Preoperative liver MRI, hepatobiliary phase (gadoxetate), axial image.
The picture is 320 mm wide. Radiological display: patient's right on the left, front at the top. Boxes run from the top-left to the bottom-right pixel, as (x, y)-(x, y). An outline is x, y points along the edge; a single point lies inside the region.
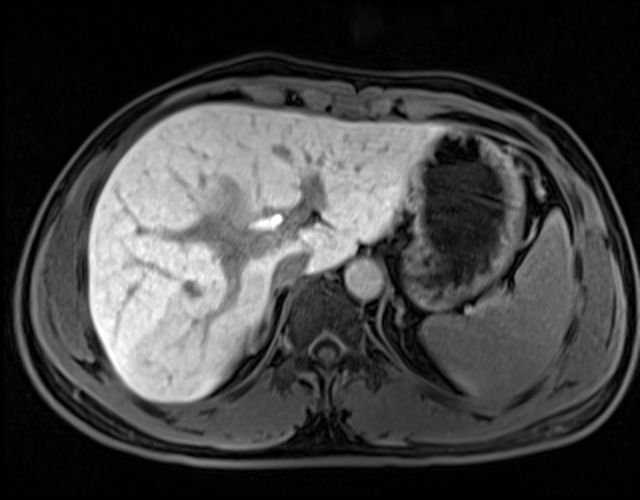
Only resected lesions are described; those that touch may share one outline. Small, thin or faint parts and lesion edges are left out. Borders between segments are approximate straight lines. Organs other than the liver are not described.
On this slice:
- Couinaud segment I: (325, 246)
- Couinaud segment III: (366, 164)
- Couinaud segment IV: (272, 152)
- Couinaud segment VII: (171, 341)
- Couinaud segment VIII: (172, 211)